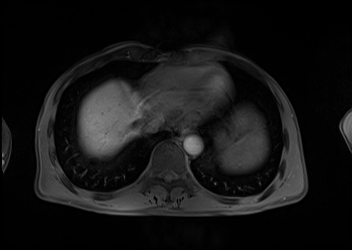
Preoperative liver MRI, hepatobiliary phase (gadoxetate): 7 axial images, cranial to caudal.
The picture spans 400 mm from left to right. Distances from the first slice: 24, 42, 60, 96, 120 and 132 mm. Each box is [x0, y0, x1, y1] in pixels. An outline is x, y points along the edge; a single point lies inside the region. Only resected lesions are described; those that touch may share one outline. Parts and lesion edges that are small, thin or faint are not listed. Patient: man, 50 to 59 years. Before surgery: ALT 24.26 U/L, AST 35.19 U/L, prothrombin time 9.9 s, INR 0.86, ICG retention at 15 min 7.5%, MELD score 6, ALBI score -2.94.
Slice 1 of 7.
Shows the liver.
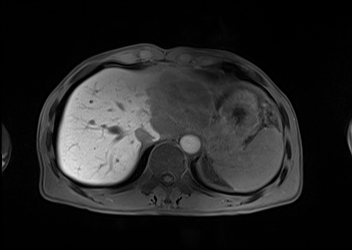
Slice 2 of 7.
Shows the liver. Lesion at [145, 71, 211, 137], measuring 81 mm on this slice, darker than the surrounding parenchyma.
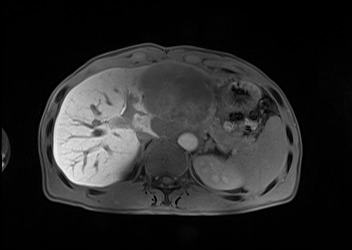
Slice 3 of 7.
Shows the liver. Lesion at [138, 61, 216, 136], 95 mm across on this slice, hypointense to the surrounding liver.
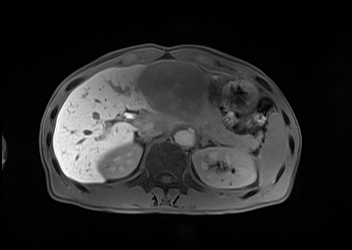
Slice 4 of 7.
Shows the liver. Lesion at [137, 60, 209, 123], 86 mm across on this slice, hypointense to the surrounding liver.
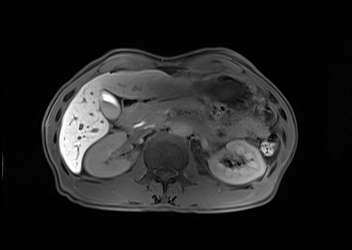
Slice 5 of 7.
Shows the liver.
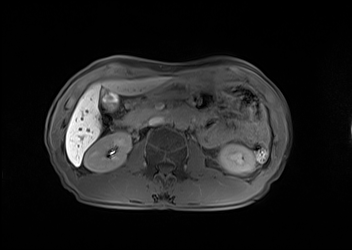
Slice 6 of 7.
Shows the liver.
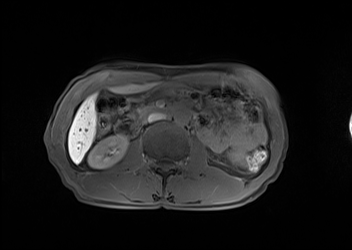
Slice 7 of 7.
Shows the liver.
Impression: lesion, up to 96 mm across; later resected. Histology of the resected specimen: hepatocellular carcinoma.
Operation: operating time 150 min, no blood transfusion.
No post-hepatectomy liver failure of grade B or C was recorded.